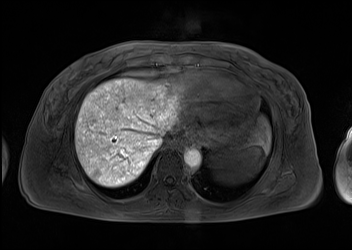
Preoperative liver MRI, hepatobiliary phase (gadoxetate), axial slice.
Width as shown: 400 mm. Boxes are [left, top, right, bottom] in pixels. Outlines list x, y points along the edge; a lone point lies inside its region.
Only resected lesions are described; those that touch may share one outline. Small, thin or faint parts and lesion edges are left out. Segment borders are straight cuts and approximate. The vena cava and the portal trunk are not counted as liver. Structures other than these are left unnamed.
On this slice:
- Liver: outline 117,77 134,77 136,79 150,83 154,83 161,79 177,81 186,87 187,97 178,121 171,129 164,133 161,138 161,143 152,152 146,167 139,176 120,187 105,187 96,183 87,175 78,158 74,147 75,125 80,107 86,96 104,81
- Spleen: outline 249,149 259,149 260,153 259,157 256,159 254,166 248,171 248,173 236,175 232,178 223,177 221,175 221,170 218,167 220,160 227,159 229,155 236,155
No resected lesion lies on this slice.